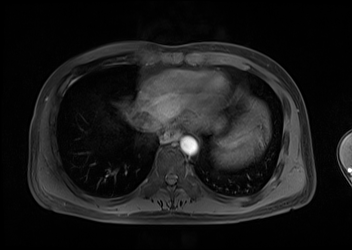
Hepatobiliary-phase MRI of the liver with Gd-EOB-DTPA, axial image.
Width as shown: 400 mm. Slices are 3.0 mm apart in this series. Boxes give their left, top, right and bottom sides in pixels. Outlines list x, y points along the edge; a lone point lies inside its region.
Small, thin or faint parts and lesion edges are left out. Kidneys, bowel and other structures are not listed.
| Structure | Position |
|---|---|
| spleen | left=225, top=145, right=253, bottom=161 |